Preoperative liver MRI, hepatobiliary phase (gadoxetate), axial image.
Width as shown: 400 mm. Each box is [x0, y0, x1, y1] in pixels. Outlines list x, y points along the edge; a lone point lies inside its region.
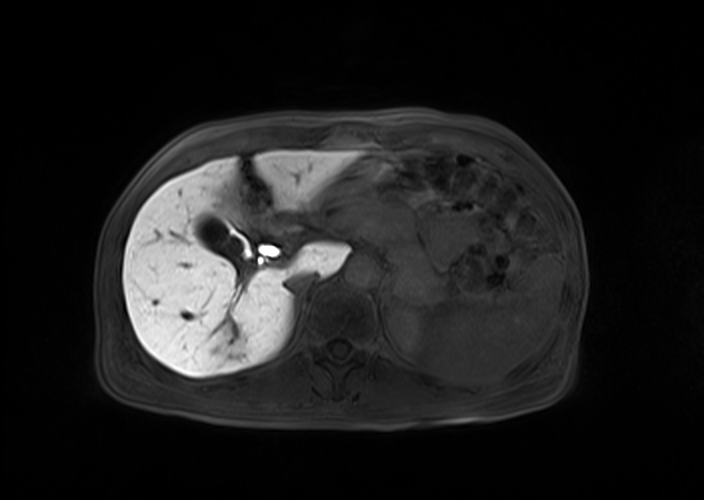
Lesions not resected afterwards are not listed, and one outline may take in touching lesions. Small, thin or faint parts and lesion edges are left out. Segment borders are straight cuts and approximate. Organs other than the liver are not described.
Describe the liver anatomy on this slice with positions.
Segment I (caudate lobe) is seen at (325, 258). Segment III (left lateral section, inferior) lies at (294, 175). Segment IV (left medial section) lies at (200, 190). Segment V (right anterior section, inferior) is seen at (167, 269). Segment VI (right posterior section, inferior): (229, 337). Focal liver lesion: [214, 320, 249, 367], longest diameter 29 mm here, hypointense relative to the liver.